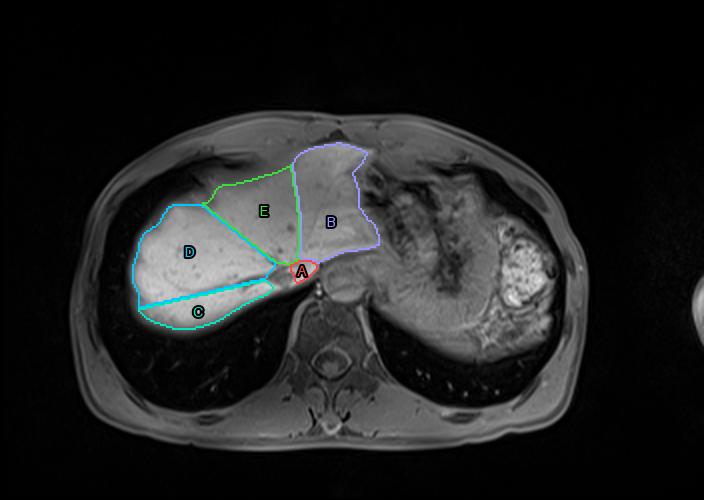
Liver MRI in the hepatobiliary phase after gadoxetic acid, axial image, with lettered outlines.
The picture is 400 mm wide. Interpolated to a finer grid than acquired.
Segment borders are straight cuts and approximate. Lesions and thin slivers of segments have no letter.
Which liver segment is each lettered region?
A: S1
B: S2
C: S7
D: S8
E: S4